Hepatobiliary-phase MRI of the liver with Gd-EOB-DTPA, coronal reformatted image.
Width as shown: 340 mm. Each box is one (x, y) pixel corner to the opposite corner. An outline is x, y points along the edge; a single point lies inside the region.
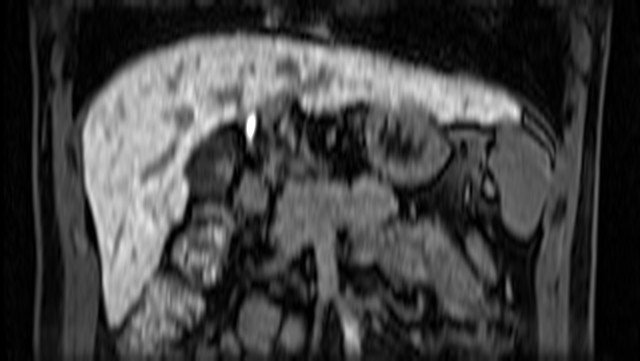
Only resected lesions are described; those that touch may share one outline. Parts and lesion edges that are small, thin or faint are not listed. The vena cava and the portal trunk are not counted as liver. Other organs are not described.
{"liver": "outline 195,34 268,34 300,39 303,45 374,51 441,79 494,85 515,102 519,117 489,117 483,123 480,117 436,117 375,101 344,101 317,112 303,106 298,95 279,95 252,112 225,117 185,159 183,212 167,227 155,269 112,325 86,190 84,125 92,102 121,68", "spleen": "(490, 130) to (547, 236)"}
This slice passes through no resected lesion.